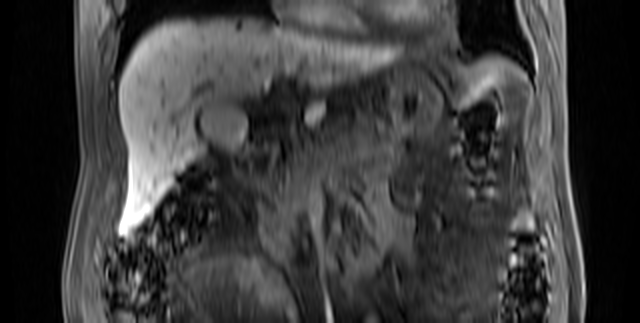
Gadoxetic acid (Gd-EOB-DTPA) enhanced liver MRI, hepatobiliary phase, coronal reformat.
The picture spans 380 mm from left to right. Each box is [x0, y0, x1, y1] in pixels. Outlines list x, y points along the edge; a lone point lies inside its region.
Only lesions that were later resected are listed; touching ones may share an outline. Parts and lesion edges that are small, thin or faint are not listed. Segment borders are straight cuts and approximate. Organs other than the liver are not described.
Segment I: outline 313,101 322,101 325,109 321,119 317,120 314,125 311,125 306,119 306,112. Segment II lies at outline 293,30 298,30 301,35 328,35 330,40 362,40 364,45 396,45 399,54 388,65 380,65 378,70 364,70 362,75 343,75 340,80 305,80 302,75 292,74. Segment IV is seen at outline 225,20 260,20 267,30 290,30 291,74 275,75 256,95 245,95 242,100 224,100. Segment V lies at outline 120,101 207,101 197,107 193,117 195,134 205,150 189,160 182,171 175,172 171,185 141,218 141,225 124,236 116,230 124,220 128,200 128,142 120,119. Segment VIII occupies outline 161,20 223,21 223,100 120,100 120,82 132,51 146,31 152,30.
No lesion that was later resected is cut by this slice.